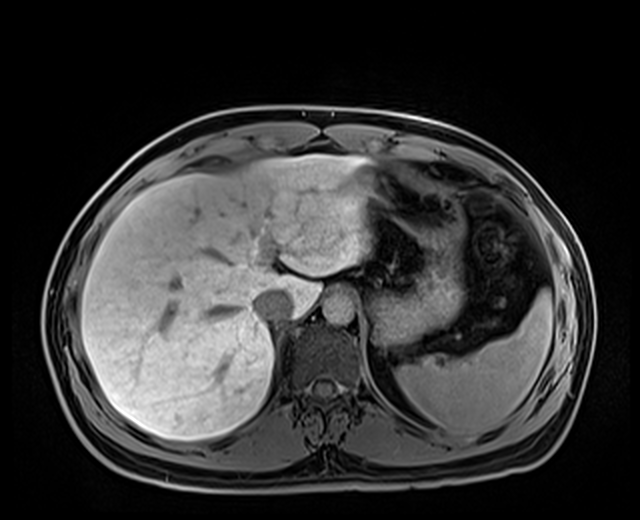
Preoperative liver MRI, hepatobiliary phase (gadoxetate), axial slice.
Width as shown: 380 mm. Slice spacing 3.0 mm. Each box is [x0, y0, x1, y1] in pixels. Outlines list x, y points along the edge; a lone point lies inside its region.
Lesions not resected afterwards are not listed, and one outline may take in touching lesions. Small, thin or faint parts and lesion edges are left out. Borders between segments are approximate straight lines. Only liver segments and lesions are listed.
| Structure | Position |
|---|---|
| Couinaud segment I | outline 272,272 293,272 317,280 321,291 313,305 299,317 294,317 292,298 281,289 266,289 264,280 |
| Couinaud segment II | outline 306,154 357,156 363,160 359,171 369,184 369,195 363,208 369,249 355,263 321,277 300,275 280,259 276,222 262,167 262,160 |
| Couinaud segment IV | outline 252,162 261,162 277,236 271,273 265,279 230,261 138,199 150,186 176,176 223,174 |
| Couinaud segment VII | outline 242,308 251,308 267,328 273,350 267,391 255,413 245,421 229,431 209,437 170,439 140,427 118,411 106,397 88,357 84,336 |
| Couinaud segment VIII | outline 136,198 230,262 261,278 265,289 253,300 251,307 82,335 82,298 94,256 114,220 |
No resected lesion lies on this slice.